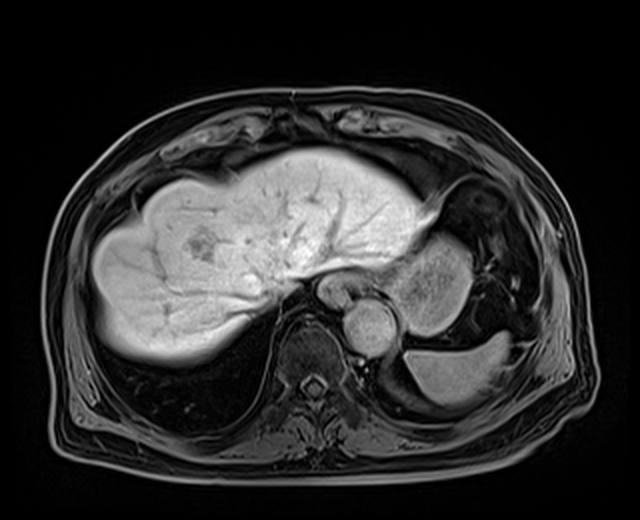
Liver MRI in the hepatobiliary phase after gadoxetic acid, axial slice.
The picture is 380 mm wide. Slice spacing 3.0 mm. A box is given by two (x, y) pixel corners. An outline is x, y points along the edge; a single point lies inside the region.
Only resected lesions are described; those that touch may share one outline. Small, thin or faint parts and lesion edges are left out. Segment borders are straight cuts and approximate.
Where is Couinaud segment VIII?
Outline (160, 188) (248, 270) (265, 280) (269, 286) (267, 303) (237, 315) (106, 321) (106, 304) (92, 273) (96, 242) (108, 228) (133, 218) (144, 202).
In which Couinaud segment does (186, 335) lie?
Couinaud segment VII.
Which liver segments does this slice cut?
Couinaud segments II, IV, VII and VIII.
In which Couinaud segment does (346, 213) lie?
Couinaud segment II.
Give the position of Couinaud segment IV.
Outline (286, 150) (291, 180) (289, 213) (293, 277) (284, 279) (279, 285) (268, 285) (261, 275) (248, 269) (194, 219) (164, 189) (164, 184) (178, 178) (223, 182).
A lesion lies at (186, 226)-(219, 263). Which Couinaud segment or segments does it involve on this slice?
Couinaud segment VIII.
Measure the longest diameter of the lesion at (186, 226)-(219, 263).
About 23 mm.
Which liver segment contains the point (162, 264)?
Couinaud segment VIII.